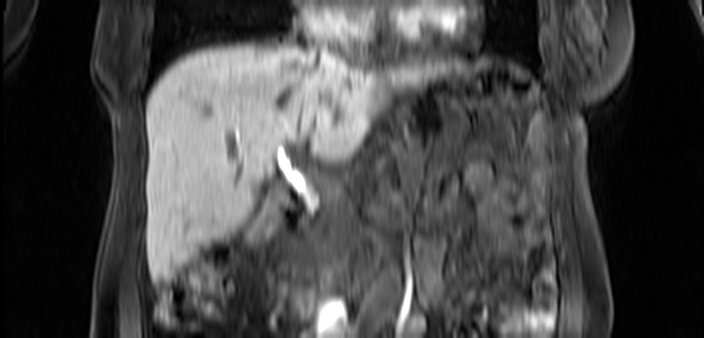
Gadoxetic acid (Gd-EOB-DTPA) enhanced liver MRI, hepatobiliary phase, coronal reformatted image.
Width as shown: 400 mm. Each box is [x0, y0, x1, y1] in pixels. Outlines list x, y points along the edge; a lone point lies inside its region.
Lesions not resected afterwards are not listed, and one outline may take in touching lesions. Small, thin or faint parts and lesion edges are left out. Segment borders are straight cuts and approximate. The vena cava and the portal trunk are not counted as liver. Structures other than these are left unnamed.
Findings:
- Liver: outline 225,42 326,42 357,74 451,72 424,89 383,99 387,109 371,117 351,157 334,163 318,157 314,120 278,142 271,178 259,180 251,209 231,236 211,237 155,279 148,262 146,101 177,58
No resected lesion lies on this slice.